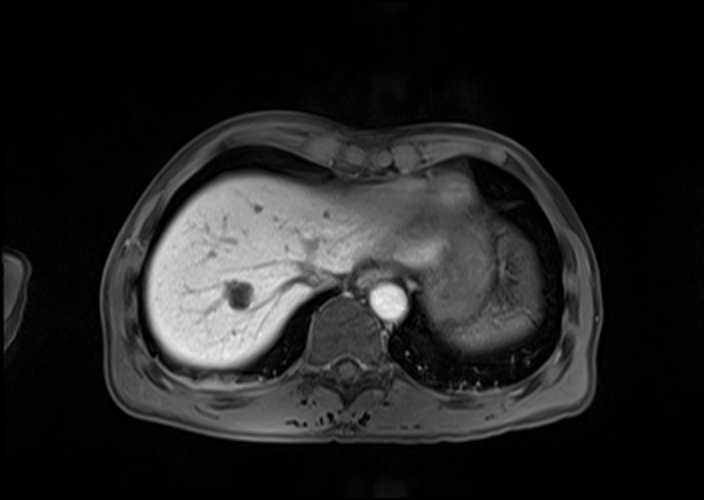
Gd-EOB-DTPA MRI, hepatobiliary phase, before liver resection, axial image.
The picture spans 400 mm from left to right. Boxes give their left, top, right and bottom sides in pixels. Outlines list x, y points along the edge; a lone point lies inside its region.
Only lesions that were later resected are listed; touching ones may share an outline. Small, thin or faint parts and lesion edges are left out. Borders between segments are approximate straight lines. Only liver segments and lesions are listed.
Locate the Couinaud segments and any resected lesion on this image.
S2 lies at (348, 230). S4 lies at (280, 215). S7: (231, 333). S8: (201, 263).
No lesion that was later resected is cut by this slice.